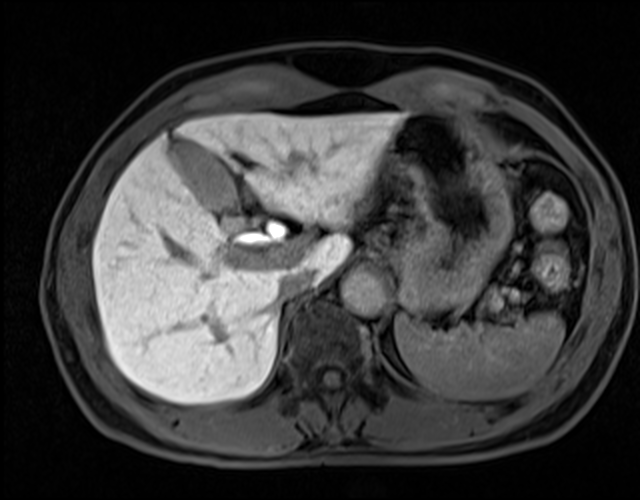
Hepatobiliary-phase MRI of the liver with Gd-EOB-DTPA, axial slice.
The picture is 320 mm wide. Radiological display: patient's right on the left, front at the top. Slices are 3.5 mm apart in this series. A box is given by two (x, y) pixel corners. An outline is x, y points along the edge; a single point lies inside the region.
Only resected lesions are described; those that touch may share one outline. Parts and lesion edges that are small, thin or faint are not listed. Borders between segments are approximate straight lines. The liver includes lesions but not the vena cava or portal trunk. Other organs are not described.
The liver lies at box (94, 136)-(279, 405) and box (172, 110)-(409, 225) and outline (336, 234) (343, 234) (351, 240) (351, 253) (319, 285) (312, 283) (312, 280) (318, 275) (313, 269) (305, 273) (292, 271) (292, 268) (298, 265) (304, 254) (318, 240). The spleen occupies (396, 314)-(563, 399).